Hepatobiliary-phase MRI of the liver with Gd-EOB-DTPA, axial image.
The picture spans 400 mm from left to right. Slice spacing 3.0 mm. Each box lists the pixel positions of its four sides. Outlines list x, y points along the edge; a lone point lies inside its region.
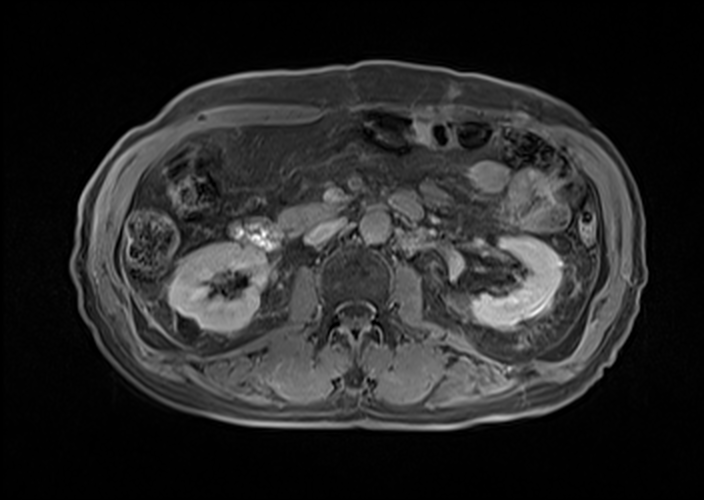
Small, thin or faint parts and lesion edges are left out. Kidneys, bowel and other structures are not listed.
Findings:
- Right paraspinal musculature: outline (286, 346) (309, 346) (316, 356) (328, 348) (341, 348) (349, 356) (349, 367) (333, 382) (329, 397) (294, 405) (268, 391) (265, 401) (252, 401) (224, 393) (208, 379) (208, 370) (220, 364) (251, 362) (263, 368) (274, 350)
- Left paraspinal musculature: outline (374, 346) (433, 348) (451, 358) (444, 374) (460, 360) (469, 360) (497, 370) (505, 385) (497, 393) (453, 405) (432, 403) (435, 387) (421, 401) (388, 405) (376, 397) (376, 386) (364, 369) (364, 354)